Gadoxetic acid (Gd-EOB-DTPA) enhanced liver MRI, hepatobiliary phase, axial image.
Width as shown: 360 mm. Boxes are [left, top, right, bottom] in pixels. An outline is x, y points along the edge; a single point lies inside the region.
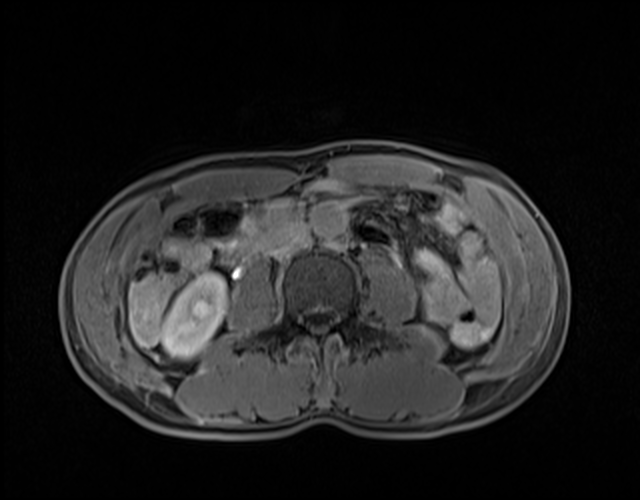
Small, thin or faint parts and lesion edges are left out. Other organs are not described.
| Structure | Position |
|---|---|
| right paraspinal musculature | outline 294,354 309,354 315,360 315,381 305,386 309,399 293,415 277,419 241,415 204,419 196,417 180,403 180,386 200,374 244,356 261,356 272,364 287,364 |
| left paraspinal musculature | outline 344,350 353,354 350,364 367,362 384,352 439,364 457,380 459,399 447,413 408,409 374,415 352,411 340,401 342,384 332,377 332,362 |